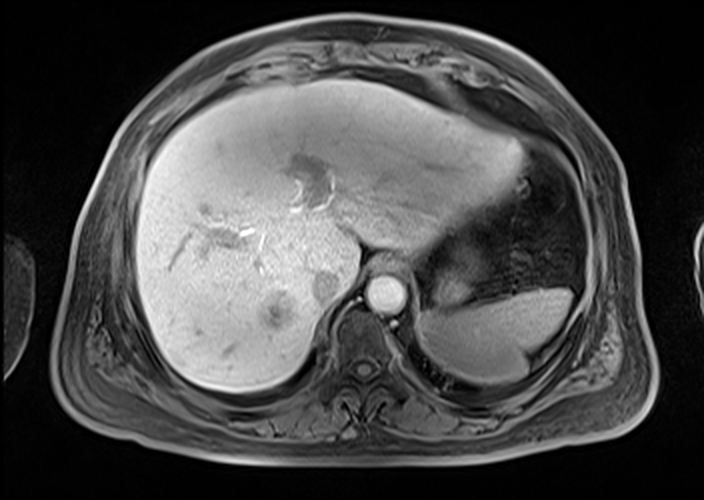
Gd-EOB-DTPA MRI, hepatobiliary phase, before liver resection, transverse slice.
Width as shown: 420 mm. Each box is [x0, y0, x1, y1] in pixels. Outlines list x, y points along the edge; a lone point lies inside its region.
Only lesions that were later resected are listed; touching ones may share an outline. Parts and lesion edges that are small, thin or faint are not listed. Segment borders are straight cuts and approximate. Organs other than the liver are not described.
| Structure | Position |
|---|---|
| segment I (caudate lobe) | (340, 252) |
| segment II (left lateral section, superior) | (395, 171) |
| segment IV (left medial section) | (260, 144) |
| segment VII (right posterior section, superior) | (240, 346) |
| segment VIII (right anterior section, superior) | (197, 244) |
| lesion | [264, 292, 295, 329]; located in segment VII; longest diameter 23 mm here |